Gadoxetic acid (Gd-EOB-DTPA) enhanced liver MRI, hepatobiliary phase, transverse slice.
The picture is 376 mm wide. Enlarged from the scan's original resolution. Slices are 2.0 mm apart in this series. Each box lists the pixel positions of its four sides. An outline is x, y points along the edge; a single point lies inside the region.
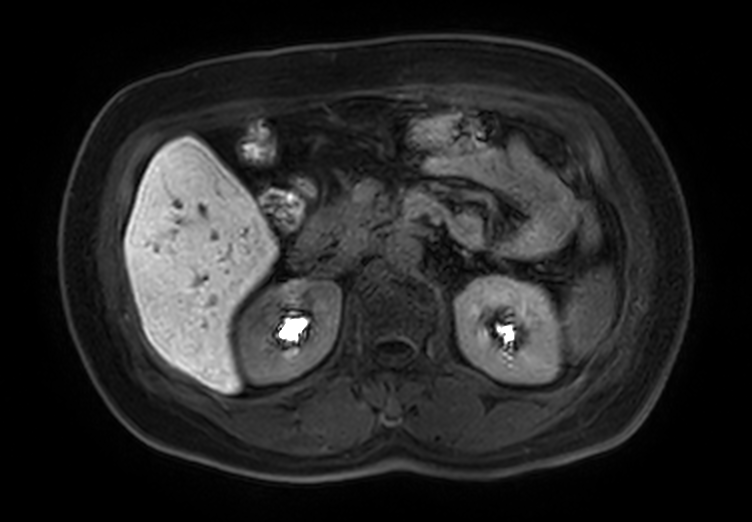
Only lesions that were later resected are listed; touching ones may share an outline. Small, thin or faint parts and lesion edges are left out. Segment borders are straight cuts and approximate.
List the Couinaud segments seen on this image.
Couinaud segments V and VI.
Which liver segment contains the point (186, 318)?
Couinaud segment VI.